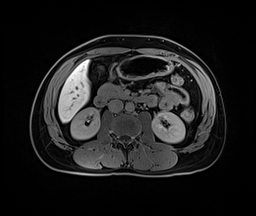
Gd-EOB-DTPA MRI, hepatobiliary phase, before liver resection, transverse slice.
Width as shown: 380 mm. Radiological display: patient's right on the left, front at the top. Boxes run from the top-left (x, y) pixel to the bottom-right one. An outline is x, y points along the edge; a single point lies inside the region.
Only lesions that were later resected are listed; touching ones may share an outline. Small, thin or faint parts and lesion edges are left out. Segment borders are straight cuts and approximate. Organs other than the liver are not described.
Couinaud segment V lies at (62, 61) to (88, 93). Couinaud segment VI is seen at (58, 92) to (88, 122).
No resected lesion lies on this slice.